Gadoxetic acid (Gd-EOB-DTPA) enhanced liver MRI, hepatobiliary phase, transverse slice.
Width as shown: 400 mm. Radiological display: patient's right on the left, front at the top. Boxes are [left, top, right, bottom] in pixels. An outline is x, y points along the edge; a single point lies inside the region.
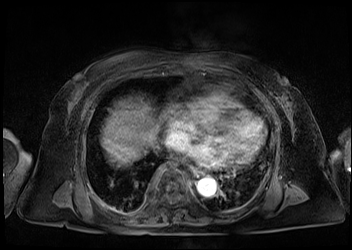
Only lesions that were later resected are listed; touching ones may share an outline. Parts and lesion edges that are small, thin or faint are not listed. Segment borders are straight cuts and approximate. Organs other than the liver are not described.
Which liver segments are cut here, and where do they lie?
S4 lies at (137, 118). S8 lies at (126, 133).
This slice passes through no resected lesion.